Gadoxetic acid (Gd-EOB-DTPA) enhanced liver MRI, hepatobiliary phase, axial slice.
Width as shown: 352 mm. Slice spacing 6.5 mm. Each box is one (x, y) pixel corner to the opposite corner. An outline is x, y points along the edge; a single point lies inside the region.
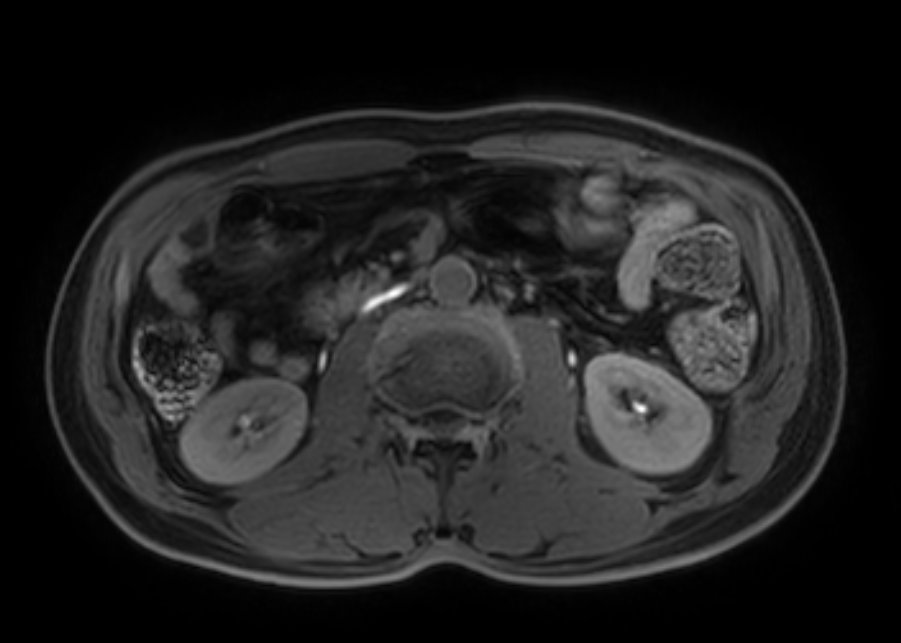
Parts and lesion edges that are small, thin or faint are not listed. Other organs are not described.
Right paraspinal musculature: outline 374,463 418,469 435,483 438,521 426,513 425,528 411,532 413,545 405,551 364,554 350,543 347,548 354,557 282,554 248,538 232,517 234,507 247,498 312,488. The left paraspinal musculature is seen at outline 516,466 640,498 648,512 643,533 612,547 565,557 549,556 555,545 550,539 542,539 530,551 476,546 478,531 456,514 458,478 470,470.